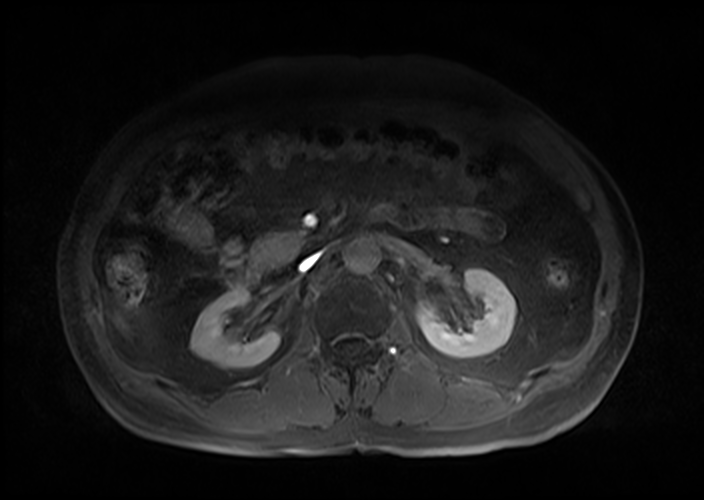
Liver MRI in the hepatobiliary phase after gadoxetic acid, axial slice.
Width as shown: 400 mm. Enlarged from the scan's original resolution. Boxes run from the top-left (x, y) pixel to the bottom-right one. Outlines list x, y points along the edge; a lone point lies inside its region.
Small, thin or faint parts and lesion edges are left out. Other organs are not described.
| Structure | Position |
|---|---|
| right paraspinal muscle group | outline 294,372 311,372 316,378 327,376 347,384 345,405 335,408 329,425 290,425 285,431 252,431 218,415 216,406 222,398 246,390 259,392 262,386 284,376 293,376 |
| left paraspinal muscle group | outline 390,360 399,360 414,370 427,372 442,386 467,384 485,388 497,396 499,407 491,415 476,419 475,423 447,429 378,423 372,419 372,412 358,403 358,386 364,374 375,374 |